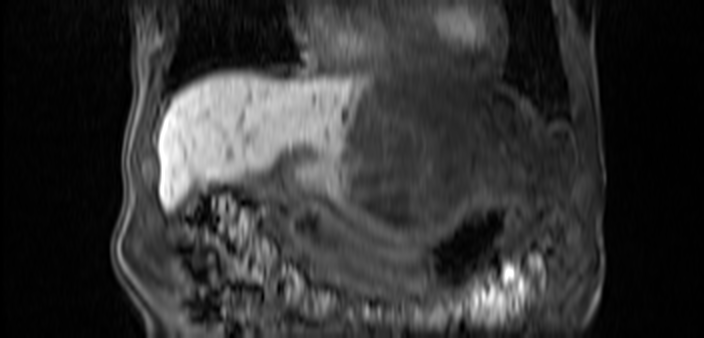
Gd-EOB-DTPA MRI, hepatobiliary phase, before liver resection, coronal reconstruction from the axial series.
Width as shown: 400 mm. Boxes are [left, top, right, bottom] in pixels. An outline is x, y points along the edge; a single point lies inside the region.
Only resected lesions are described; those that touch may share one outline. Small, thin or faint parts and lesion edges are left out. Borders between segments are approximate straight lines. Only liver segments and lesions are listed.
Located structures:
- Segment 2: outline 319,74 354,74 357,79 456,74 470,79 501,117 491,120 487,130 507,138 513,157 318,157 304,146 304,138 312,80
- Segment 3: outline 313,158 514,158 523,165 525,183 506,205 467,194 443,212 432,231 418,237 375,237 362,221 347,221 342,210 335,210 320,184 294,178 298,165
- Segment 4: outline 205,74 310,79 309,120 303,146 283,147 280,152 275,152 271,167 258,179 193,189 174,216 165,216 158,188 160,169 166,162 164,117 174,96
- Segment 8: outline 159,121 163,121 163,135 165,138 165,146 163,149 163,157 165,162 160,168 156,162 156,138 160,130 158,125
- Liver lesion: [338, 74, 525, 237]; located in segments 2 and 3; 108 mm across on this slice; hypointense relative to the liver